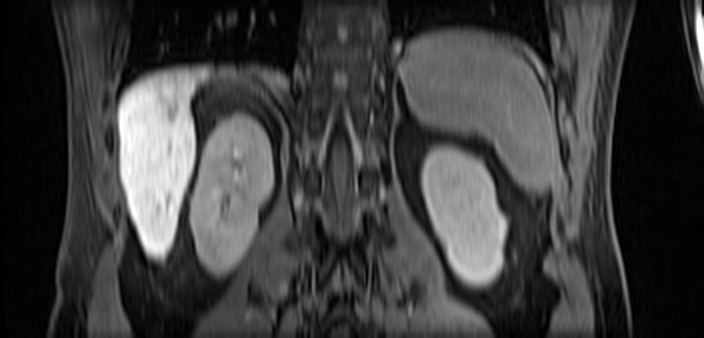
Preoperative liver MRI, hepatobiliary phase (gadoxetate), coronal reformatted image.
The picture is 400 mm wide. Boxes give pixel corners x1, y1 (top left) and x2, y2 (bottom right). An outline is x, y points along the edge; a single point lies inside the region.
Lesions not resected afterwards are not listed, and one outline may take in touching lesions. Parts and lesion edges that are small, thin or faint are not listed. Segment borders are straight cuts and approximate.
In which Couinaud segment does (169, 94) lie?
Couinaud segment VII.
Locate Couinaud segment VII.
Outline 197,63 208,63 209,67 207,77 195,85 195,93 187,107 191,115 120,115 122,96 134,88 135,79 150,79 165,69 194,69.
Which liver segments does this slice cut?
Couinaud segments VI and VII.